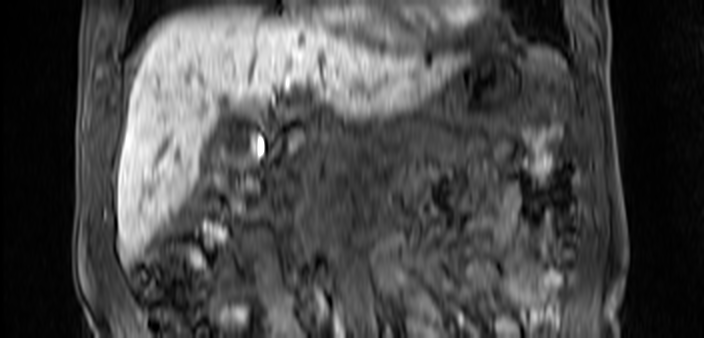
Preoperative liver MRI, hepatobiliary phase (gadoxetate), coronal reformatted image.
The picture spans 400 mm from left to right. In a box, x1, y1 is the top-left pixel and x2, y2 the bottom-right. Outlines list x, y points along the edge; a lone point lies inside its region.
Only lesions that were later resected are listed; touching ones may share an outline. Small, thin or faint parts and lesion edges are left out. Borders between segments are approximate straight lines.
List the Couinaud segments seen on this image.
Couinaud segments II, III, IV, V and VIII.
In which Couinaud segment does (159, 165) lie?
Couinaud segment V.
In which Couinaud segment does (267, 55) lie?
Couinaud segment IV.
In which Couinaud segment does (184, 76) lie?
Couinaud segment VIII.